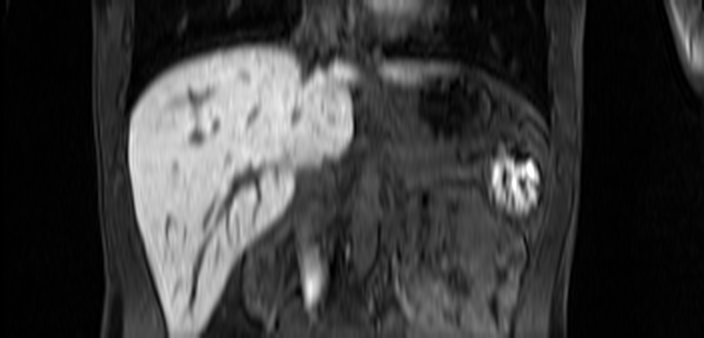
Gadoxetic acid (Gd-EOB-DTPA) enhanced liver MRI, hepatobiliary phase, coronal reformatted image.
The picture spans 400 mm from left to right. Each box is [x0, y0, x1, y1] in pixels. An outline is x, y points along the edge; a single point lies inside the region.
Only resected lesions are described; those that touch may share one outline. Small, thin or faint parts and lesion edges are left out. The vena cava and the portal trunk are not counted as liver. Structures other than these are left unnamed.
The liver is seen at outline 233,42 285,48 297,69 326,69 343,58 359,69 455,67 427,83 388,83 376,73 349,83 355,120 343,157 293,170 289,204 231,265 205,331 168,337 134,215 130,112 144,85 169,63.
No lesion that was later resected is cut by this slice.